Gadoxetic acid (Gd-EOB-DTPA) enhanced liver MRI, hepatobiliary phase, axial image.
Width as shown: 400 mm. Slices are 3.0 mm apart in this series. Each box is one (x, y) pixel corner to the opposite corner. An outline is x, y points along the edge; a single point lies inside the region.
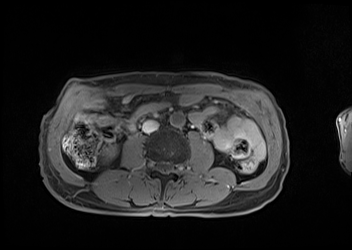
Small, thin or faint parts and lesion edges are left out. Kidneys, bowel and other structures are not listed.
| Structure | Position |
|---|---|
| right back muscle group (paraspinal) | (94, 178) to (156, 206) |
| left back muscle group (paraspinal) | (164, 181) to (226, 205) |